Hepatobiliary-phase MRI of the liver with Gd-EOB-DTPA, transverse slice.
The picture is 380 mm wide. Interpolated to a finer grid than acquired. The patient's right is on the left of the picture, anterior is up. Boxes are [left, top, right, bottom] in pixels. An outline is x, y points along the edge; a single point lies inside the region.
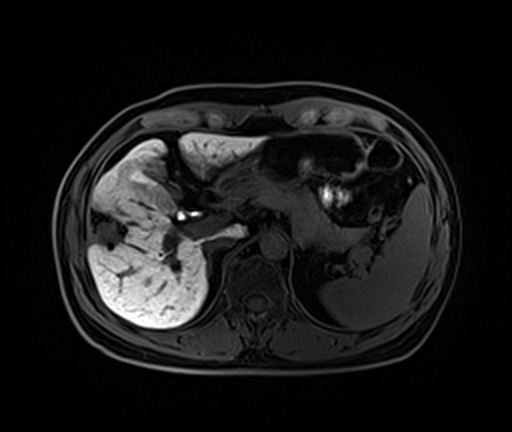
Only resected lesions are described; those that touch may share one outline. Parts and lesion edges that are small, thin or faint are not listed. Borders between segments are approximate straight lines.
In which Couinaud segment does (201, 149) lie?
Couinaud segment III.
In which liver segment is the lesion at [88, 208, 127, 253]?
Couinaud segment V.
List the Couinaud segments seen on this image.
Couinaud segments I, III, IV, V and VI.
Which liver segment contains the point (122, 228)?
Couinaud segment V.
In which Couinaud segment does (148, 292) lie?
Couinaud segment VI.